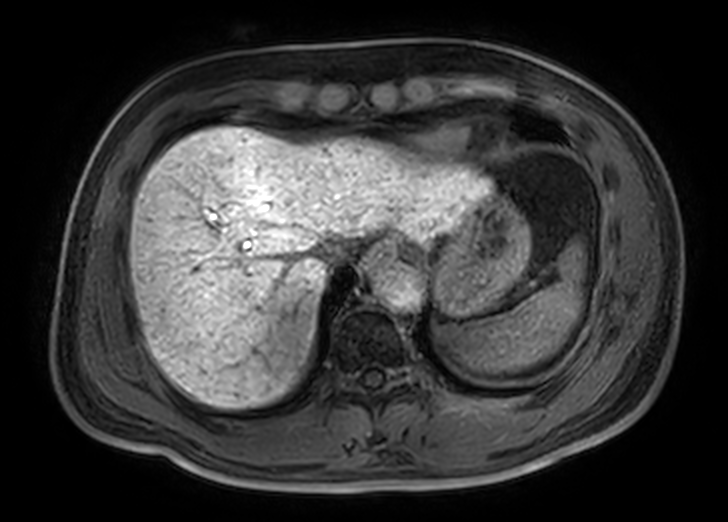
Gadoxetic acid (Gd-EOB-DTPA) enhanced liver MRI, hepatobiliary phase, axial slice.
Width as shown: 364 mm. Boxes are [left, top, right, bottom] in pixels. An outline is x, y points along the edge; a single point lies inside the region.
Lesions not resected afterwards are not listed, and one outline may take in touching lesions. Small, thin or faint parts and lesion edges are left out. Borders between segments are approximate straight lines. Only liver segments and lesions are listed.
{"segment 2": "outline 336,140 369,140 424,164 459,166 485,178 489,189 453,227 423,241 393,225 380,225 357,235 333,229 318,235 292,144 323,146", "segment 4": "outline 214,128 247,128 291,144 317,237 170,153 182,140", "segment 7": "outline 302,254 321,266 323,287 305,363 297,379 281,395 257,405 222,407 200,399 166,373 146,337 132,270", "segment 8": "outline 168,152 305,230 315,238 313,245 301,255 132,269 134,204 146,176"}